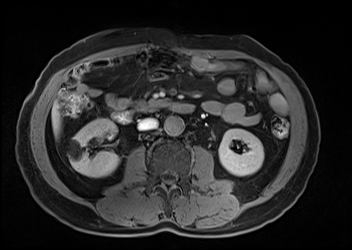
Liver MRI in the hepatobiliary phase after gadoxetic acid, axial image.
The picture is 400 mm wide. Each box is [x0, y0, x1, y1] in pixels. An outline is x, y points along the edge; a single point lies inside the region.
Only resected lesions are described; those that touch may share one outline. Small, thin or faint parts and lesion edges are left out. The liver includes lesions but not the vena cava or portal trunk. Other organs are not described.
The liver is seen at outline 56,99 57,99 56,104 58,105 58,112 60,117 60,131 57,139 55,139 52,125 52,107. The right back muscle group (paraspinal) is seen at outline 133,191 136,191 145,196 150,193 154,193 162,199 162,212 158,215 158,220 155,223 118,225 107,219 101,213 100,207 98,206 101,201 118,198 119,196. The left back muscle group (paraspinal) occupies outline 177,194 187,198 191,196 232,198 238,204 238,212 230,221 216,227 198,227 197,220 190,224 184,224 178,220 175,207 172,203 174,195.